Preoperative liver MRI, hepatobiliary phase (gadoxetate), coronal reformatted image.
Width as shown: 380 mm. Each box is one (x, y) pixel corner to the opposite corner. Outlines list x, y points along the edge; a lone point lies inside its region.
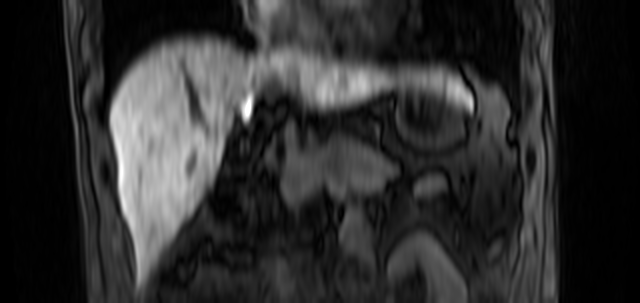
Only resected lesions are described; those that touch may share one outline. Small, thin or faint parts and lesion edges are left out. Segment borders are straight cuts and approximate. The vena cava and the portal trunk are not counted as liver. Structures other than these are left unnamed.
The liver is seen at outline 185,30 210,30 235,51 329,56 375,71 452,71 463,77 465,89 377,90 366,100 334,110 309,105 286,85 239,100 223,127 221,160 211,185 147,271 139,272 118,190 112,102 134,61 167,35.
No resected lesion lies on this slice.